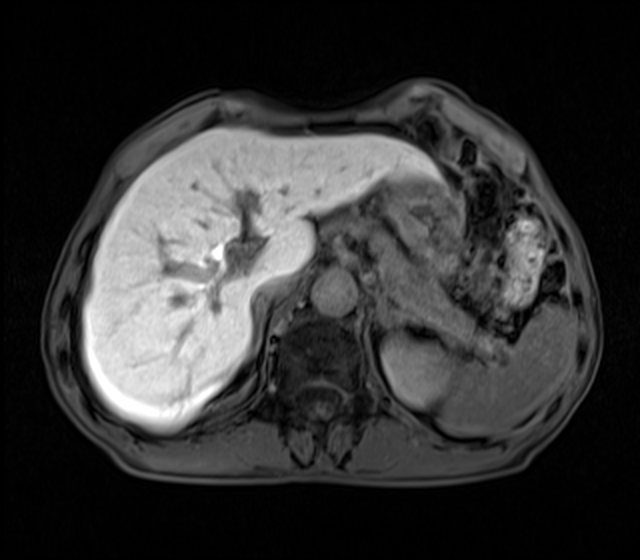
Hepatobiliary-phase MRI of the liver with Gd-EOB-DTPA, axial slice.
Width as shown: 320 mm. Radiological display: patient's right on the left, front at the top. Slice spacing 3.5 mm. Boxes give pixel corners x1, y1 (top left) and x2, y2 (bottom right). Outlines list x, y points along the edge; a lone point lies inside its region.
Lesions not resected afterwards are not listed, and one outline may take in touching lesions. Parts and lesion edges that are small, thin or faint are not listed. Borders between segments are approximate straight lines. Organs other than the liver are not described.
Segment I lies at outline 300,218 309,220 315,228 315,253 297,271 254,289 250,274 268,238. Segment III is seen at outline 246,128 269,130 272,134 391,134 419,146 437,164 443,183 376,183 347,207 307,219 300,217 262,245 250,213. Segment IV lies at outline 226,126 245,126 249,213 263,246 255,263 134,187 140,174 168,152 202,132. Segment V occupies outline 132,186 253,262 249,274 253,291 88,299 94,256 104,228. Segment VI occupies outline 250,292 249,351 229,383 183,427 173,431 138,427 110,409 92,387 82,347 86,300.
No resected lesion lies on this slice.